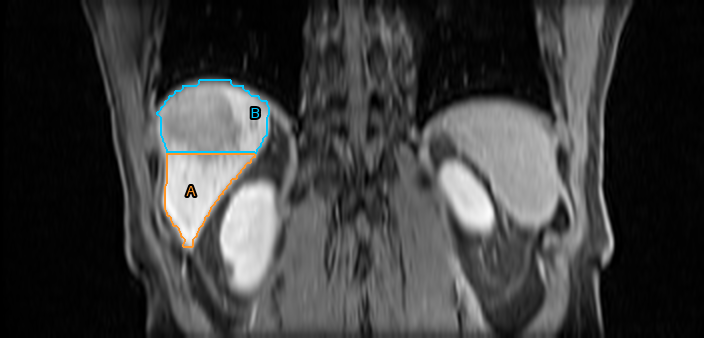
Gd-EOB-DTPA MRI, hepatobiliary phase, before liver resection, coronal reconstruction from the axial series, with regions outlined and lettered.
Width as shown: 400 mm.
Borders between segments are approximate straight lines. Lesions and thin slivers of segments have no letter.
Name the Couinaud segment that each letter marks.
A: segment VI
B: segment VII